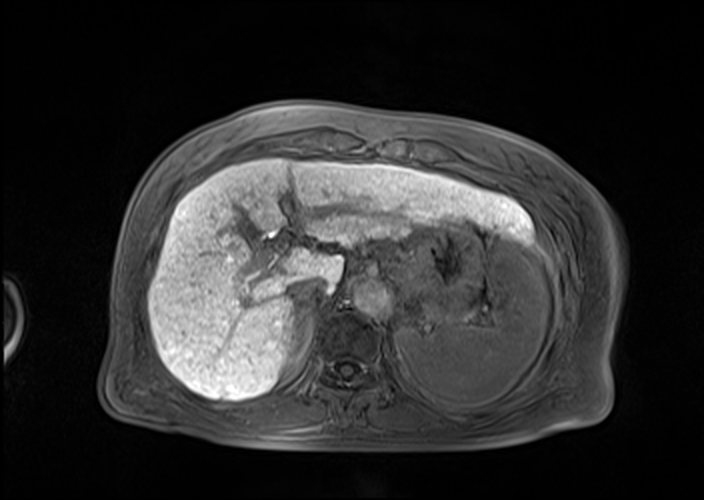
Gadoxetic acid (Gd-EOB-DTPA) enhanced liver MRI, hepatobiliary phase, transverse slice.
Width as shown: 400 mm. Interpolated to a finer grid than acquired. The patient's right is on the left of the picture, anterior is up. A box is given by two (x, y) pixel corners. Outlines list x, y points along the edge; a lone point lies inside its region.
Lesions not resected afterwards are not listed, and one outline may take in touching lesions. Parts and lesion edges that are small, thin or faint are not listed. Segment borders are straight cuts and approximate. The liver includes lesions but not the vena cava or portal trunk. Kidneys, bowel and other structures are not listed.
The liver lies at outline (262, 160) (445, 174) (519, 202) (533, 237) (438, 215) (401, 237) (328, 243) (308, 233) (293, 187) (277, 233) (238, 211) (233, 231) (251, 248) (254, 280) (283, 270) (296, 248) (341, 256) (343, 271) (333, 291) (321, 275) (283, 288) (289, 325) (271, 387) (210, 397) (162, 361) (150, 278) (176, 204) (204, 180). Spleen: outline (502, 242) (511, 242) (525, 252) (539, 266) (547, 284) (549, 315) (541, 347) (523, 375) (503, 389) (481, 399) (448, 399) (416, 377) (396, 334) (409, 328) (429, 340) (454, 326) (493, 326) (500, 304) (490, 262).